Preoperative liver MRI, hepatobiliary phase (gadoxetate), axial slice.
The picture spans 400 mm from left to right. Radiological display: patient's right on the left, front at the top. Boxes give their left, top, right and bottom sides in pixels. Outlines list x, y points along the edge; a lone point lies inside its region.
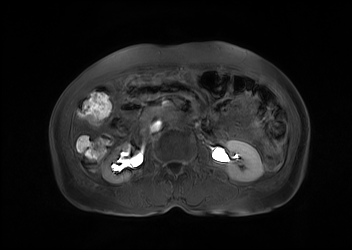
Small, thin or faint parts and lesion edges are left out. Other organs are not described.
{"right paraspinal musculature": "(157, 191)", "left paraspinal musculature": "(208, 189)"}